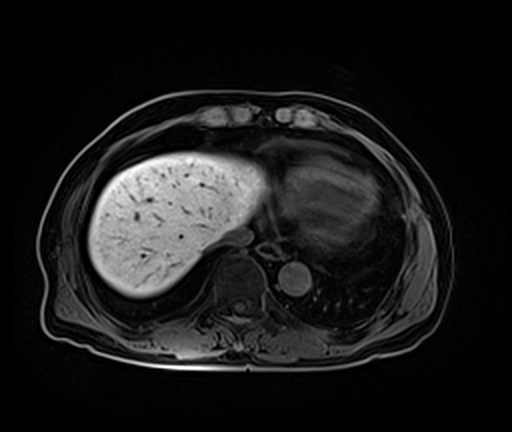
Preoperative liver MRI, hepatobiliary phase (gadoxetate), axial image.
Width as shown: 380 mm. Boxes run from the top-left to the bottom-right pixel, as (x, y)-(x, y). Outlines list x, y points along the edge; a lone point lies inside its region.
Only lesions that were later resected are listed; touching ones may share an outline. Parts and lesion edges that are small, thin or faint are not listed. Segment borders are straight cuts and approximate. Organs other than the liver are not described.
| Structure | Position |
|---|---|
| S2 | outline (202, 154) (247, 162) (261, 170) (265, 182) (263, 195) (245, 221) (221, 235) (216, 225) |
| S4 | outline (182, 152) (201, 154) (219, 235) (212, 233) (161, 195) (124, 173) (124, 170) (150, 158) |
| S7 | outline (90, 248) (203, 249) (193, 265) (165, 289) (149, 295) (130, 295) (120, 291) (100, 275) (92, 261) |
| S8 | outline (122, 172) (219, 237) (205, 247) (90, 247) (88, 238) (96, 204) (106, 186) |